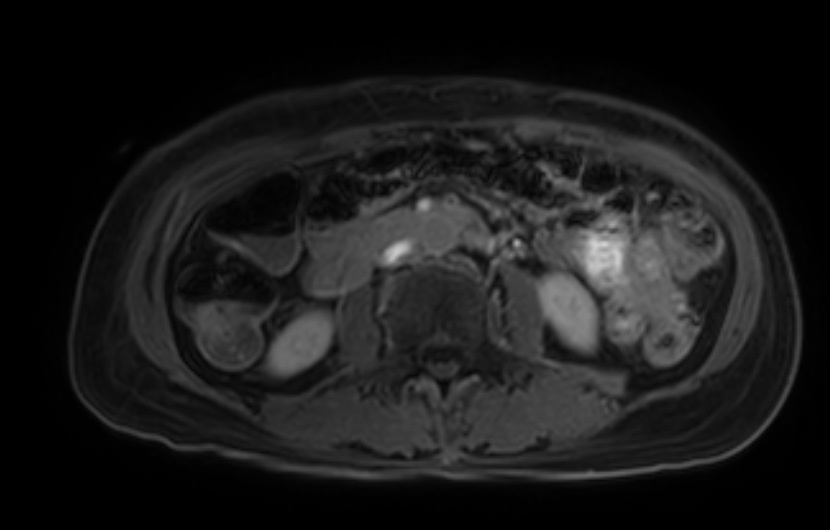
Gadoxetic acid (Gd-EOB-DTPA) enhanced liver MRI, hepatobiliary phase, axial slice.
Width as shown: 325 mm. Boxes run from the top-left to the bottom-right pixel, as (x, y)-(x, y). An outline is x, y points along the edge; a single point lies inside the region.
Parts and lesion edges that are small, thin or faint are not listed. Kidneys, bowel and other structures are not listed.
{"right back muscle group (paraspinal)": "outline (338, 390) (346, 390) (353, 402) (367, 403) (376, 411) (417, 409) (422, 416) (418, 445) (389, 453) (358, 438) (328, 444) (290, 439) (266, 428) (260, 416) (265, 406) (316, 406) (319, 398)", "left back muscle group (paraspinal)": "outline (552, 381) (604, 403) (602, 423) (565, 442) (538, 435) (512, 454) (485, 454) (491, 446) (488, 440) (471, 447) (464, 443) (460, 425) (478, 404)"}